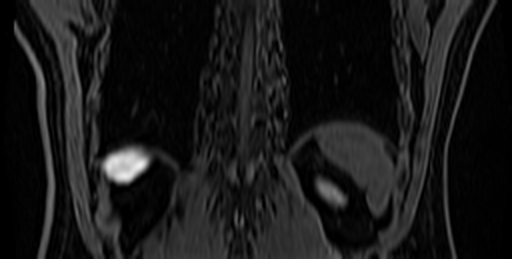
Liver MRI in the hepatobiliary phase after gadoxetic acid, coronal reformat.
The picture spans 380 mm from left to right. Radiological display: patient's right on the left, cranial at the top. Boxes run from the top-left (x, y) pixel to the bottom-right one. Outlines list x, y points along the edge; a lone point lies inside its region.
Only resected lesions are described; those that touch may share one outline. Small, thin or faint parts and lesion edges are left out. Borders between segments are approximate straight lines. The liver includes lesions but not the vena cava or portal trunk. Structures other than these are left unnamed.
The liver lies at outline 122,150 135,150 137,154 143,154 145,159 143,168 128,181 117,181 114,177 109,177 104,168 110,154 120,154. The spleen occupies outline 327,125 364,125 379,138 391,171 391,184 385,205 377,213 374,213 368,201 366,187 357,185 346,169 324,156 318,138.